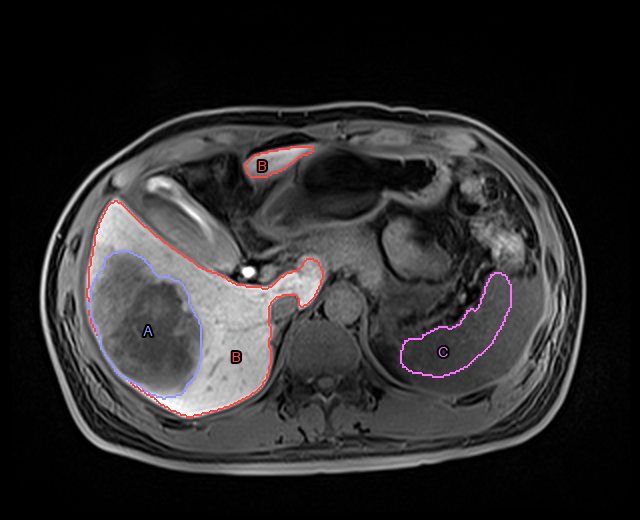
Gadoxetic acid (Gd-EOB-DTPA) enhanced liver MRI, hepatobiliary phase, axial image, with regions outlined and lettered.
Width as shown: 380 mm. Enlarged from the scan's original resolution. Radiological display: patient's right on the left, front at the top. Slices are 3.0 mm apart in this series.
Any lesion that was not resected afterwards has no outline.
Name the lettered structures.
A: liver lesion (later resected)
B: liver
C: spleen